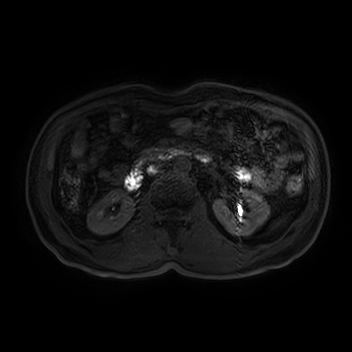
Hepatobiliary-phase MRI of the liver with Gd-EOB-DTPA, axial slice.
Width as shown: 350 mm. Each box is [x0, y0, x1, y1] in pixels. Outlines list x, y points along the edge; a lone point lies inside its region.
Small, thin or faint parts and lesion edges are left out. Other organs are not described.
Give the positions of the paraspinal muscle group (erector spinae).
The right paraspinal muscle group (erector spinae) lies at outline 150,227 166,229 170,236 167,245 163,246 165,254 158,260 145,265 128,267 107,262 96,254 99,247 124,243 126,239 135,232. Left paraspinal muscle group (erector spinae): outline 196,227 209,230 225,242 252,251 253,256 244,263 233,266 232,268 218,270 203,269 185,262 183,260 183,250 186,247 181,243 179,234 183,229 191,230.